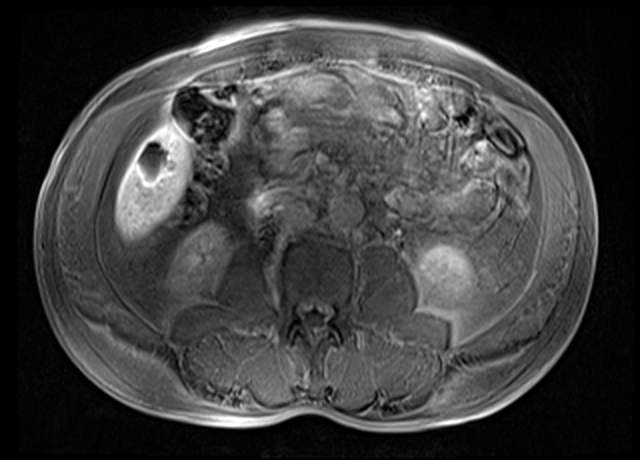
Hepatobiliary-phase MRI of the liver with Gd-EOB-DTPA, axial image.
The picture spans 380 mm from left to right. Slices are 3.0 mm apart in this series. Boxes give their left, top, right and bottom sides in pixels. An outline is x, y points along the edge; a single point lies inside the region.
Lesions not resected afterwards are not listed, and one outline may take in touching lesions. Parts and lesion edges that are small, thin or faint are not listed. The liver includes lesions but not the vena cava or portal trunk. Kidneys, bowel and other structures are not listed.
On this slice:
- Liver: left=116, top=124, right=189, bottom=237
- Right back muscle group (paraspinal): left=186, top=338, right=305, bottom=405
- Left back muscle group (paraspinal): left=326, top=338, right=439, bottom=409
No resected lesion lies on this slice.